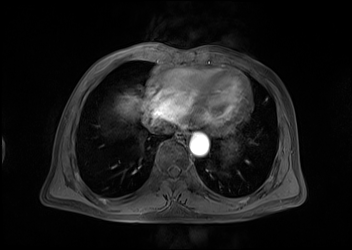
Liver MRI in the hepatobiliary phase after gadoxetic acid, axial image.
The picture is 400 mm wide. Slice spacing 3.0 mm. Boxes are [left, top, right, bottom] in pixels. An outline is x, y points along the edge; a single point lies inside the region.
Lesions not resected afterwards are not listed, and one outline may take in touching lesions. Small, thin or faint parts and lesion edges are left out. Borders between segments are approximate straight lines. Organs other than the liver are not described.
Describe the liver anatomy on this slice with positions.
Segment VIII lies at outline 124,88 133,88 135,91 136,90 142,100 144,109 146,110 145,117 125,124 118,123 114,117 110,114 110,105 113,96 123,90.